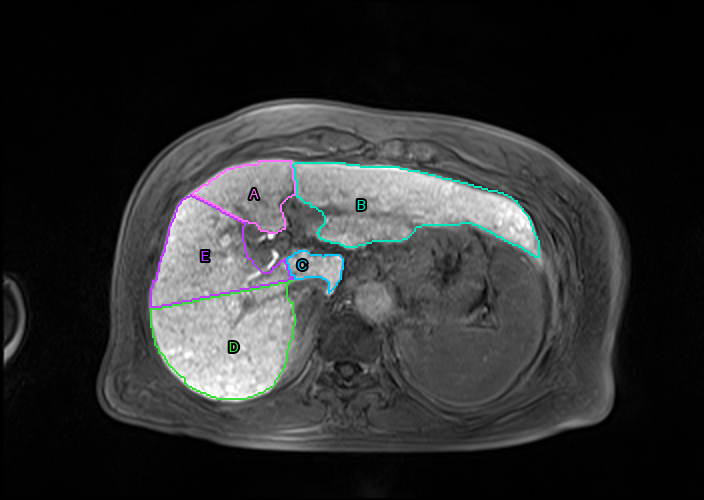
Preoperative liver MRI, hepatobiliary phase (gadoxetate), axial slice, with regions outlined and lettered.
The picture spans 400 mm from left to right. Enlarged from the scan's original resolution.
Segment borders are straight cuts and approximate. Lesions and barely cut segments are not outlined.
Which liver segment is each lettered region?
A: segment IV
B: segment III
C: segment I
D: segment VII
E: segment VIII